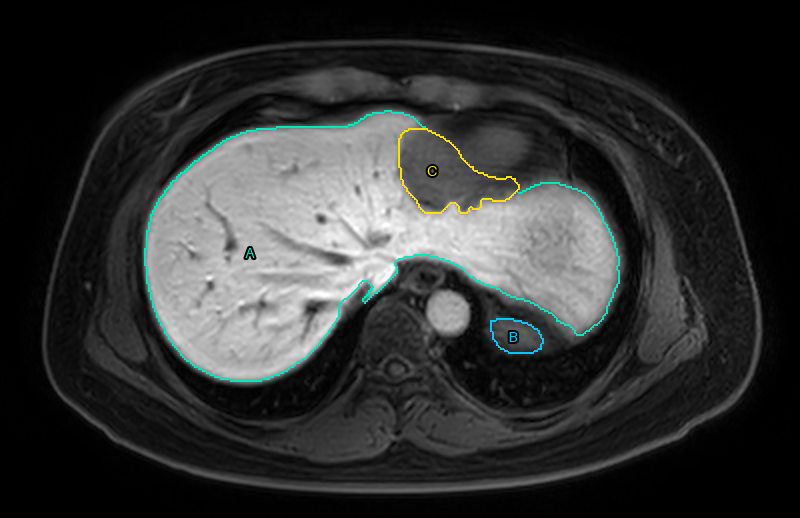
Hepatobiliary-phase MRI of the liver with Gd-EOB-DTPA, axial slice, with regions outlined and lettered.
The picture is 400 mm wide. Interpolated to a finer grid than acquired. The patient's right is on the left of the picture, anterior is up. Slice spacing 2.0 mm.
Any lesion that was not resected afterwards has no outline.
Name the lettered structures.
A: liver
B: spleen
C: lesion (later resected)